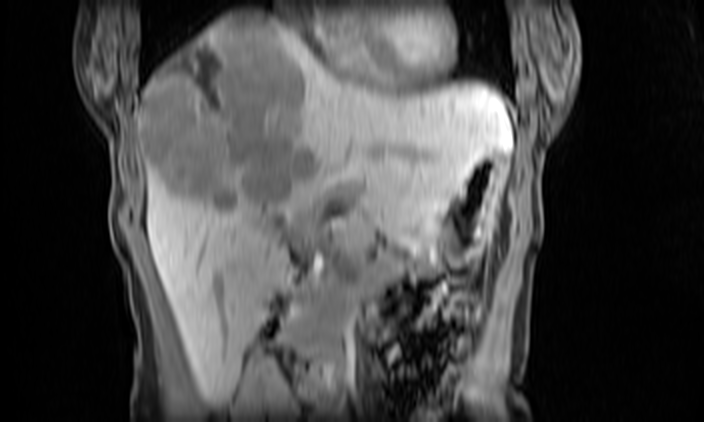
Hepatobiliary-phase MRI of the liver with Gd-EOB-DTPA, coronal reformatted image.
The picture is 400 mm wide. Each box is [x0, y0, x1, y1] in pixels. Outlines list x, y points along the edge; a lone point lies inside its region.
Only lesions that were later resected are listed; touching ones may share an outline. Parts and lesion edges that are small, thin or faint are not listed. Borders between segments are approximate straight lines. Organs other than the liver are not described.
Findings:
- Couinaud segment I: outline 344,211 362,211 367,217 367,225 377,228 373,233 375,241 364,252 339,252 336,247 328,246 328,222 333,216 342,216
- Couinaud segment II: outline 457,79 494,84 503,96 513,133 509,156 483,157 479,167 463,180 463,189 364,189 368,143 376,141 376,90 383,95 426,95 429,90 455,84
- Couinaud segment III: outline 364,190 465,193 455,194 449,201 435,246 419,249 427,257 408,257 410,247 389,242 376,226 368,225 362,210 354,210
- Couinaud segment IV: outline 332,74 336,84 362,84 365,90 375,90 375,141 367,143 369,156 363,175 363,193 361,199 355,201 353,210 332,210
- Couinaud segment V: outline 148,232 295,233 285,244 289,272 295,278 267,302 233,388 221,397 228,405 211,405 200,388 178,317 166,286 160,283
- Couinaud segment VIII: outline 224,11 263,11 273,21 284,21 309,43 323,72 331,74 331,215 303,215 291,222 293,231 148,231 148,175 136,112 156,69 196,42
- Liver lesion: outline 226,11 264,16 295,38 289,53 307,54 313,83 305,125 321,154 319,172 299,199 276,210 165,210 144,162 136,112 154,75; located in Couinaud segment VIII; measuring 124 mm on this slice; hypointense to the surrounding liver